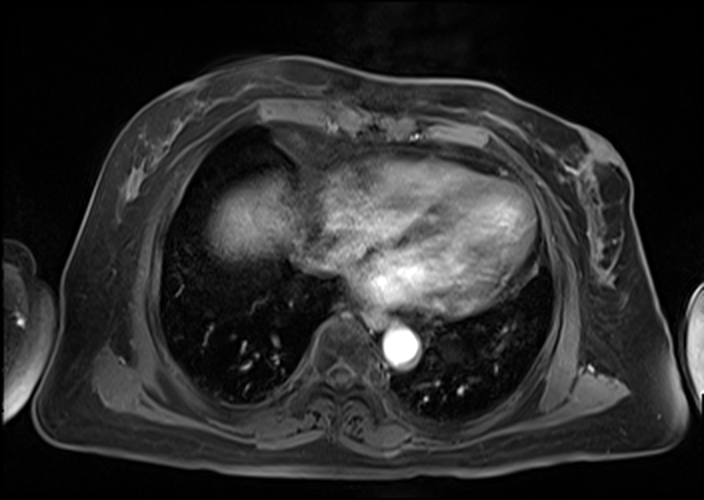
Gd-EOB-DTPA MRI, hepatobiliary phase, before liver resection, axial image.
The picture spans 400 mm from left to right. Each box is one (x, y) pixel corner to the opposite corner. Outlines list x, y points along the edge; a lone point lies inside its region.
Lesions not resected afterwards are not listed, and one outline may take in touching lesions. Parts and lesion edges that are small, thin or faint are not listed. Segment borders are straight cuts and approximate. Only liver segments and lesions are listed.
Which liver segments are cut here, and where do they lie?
Segment IV lies at (269, 196). Segment VIII is seen at (256, 216).